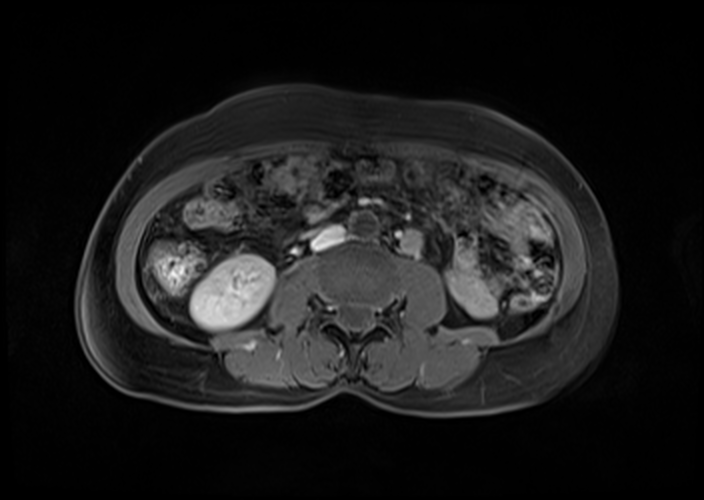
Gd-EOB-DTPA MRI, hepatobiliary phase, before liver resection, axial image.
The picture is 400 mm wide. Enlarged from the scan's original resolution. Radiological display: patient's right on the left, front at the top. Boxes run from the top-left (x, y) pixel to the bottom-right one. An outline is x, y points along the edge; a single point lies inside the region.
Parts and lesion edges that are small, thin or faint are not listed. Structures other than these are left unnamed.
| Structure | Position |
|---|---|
| right paraspinal muscle group (erector spinae) | outline 290,326 312,336 325,334 325,339 337,346 337,361 329,381 258,383 230,369 224,361 236,344 271,338 |
| left paraspinal muscle group (erector spinae) | outline 404,328 415,328 424,338 438,342 469,344 479,350 479,361 471,373 443,387 413,381 397,389 382,387 368,377 366,344 391,340 394,334 399,338 |